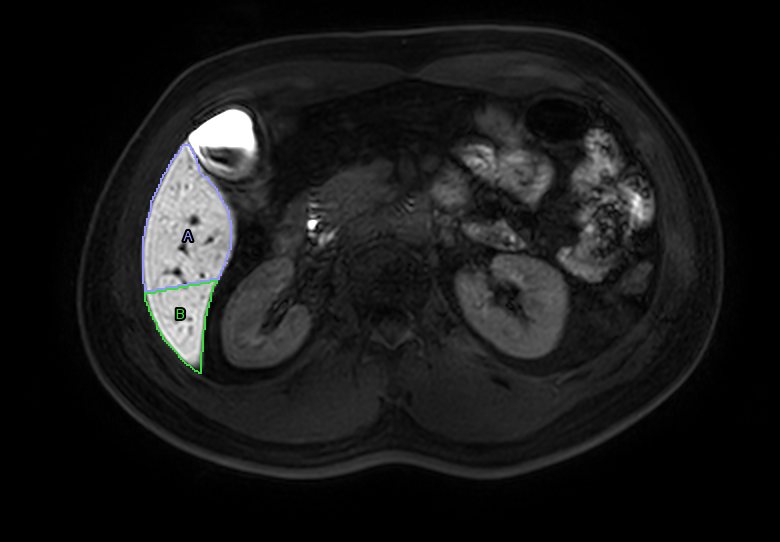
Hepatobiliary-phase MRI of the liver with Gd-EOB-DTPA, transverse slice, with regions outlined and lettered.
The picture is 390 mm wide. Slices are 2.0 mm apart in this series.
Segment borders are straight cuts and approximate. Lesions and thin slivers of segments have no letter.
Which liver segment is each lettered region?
A: segment V (right anterior section, inferior)
B: segment VI (right posterior section, inferior)